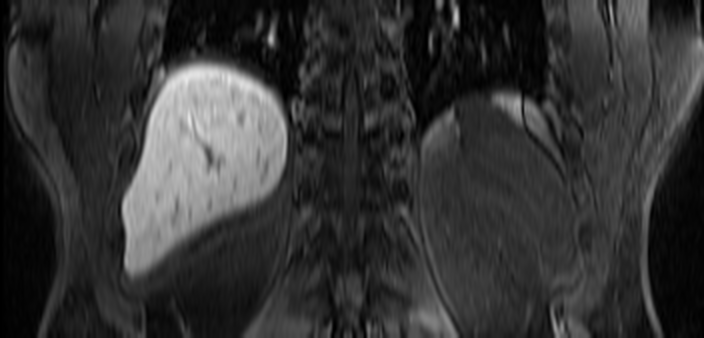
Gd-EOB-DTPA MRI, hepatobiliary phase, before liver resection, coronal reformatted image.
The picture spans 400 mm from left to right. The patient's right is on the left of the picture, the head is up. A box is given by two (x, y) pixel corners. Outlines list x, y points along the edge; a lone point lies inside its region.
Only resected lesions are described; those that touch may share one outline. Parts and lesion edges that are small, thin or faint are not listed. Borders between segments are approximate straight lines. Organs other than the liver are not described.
Segment VI (right posterior section, inferior) is seen at outline (141, 153) (284, 153) (285, 162) (275, 188) (264, 200) (245, 205) (242, 210) (229, 210) (226, 216) (216, 216) (206, 226) (191, 231) (150, 268) (143, 268) (140, 274) (131, 274) (124, 257) (126, 223) (122, 207). Segment VII (right posterior section, superior) is seen at outline (185, 69) (232, 69) (247, 85) (268, 90) (281, 112) (287, 133) (286, 153) (142, 152) (142, 138) (152, 107) (166, 85).